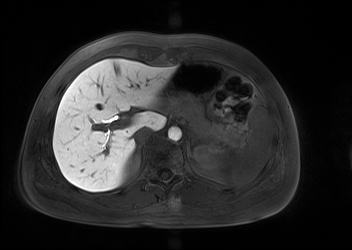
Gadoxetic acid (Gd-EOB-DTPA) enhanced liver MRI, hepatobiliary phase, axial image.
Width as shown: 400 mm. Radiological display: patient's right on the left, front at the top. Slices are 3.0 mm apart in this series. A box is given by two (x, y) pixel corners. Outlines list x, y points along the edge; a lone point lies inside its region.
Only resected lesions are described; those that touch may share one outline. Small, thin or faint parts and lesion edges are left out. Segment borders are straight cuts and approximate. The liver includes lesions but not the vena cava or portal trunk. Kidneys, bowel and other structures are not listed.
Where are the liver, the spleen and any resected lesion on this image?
The liver occupies outline (105, 59) (176, 68) (150, 103) (131, 105) (128, 110) (109, 119) (109, 129) (113, 131) (131, 127) (135, 124) (133, 117) (145, 111) (162, 115) (165, 122) (156, 130) (148, 126) (137, 128) (130, 135) (134, 145) (124, 163) (119, 184) (91, 191) (65, 177) (55, 156) (53, 137) (58, 108) (66, 90) (88, 67). Spleen: outline (259, 108) (266, 112) (268, 124) (270, 125) (270, 144) (268, 145) (266, 159) (248, 179) (234, 181) (232, 180) (232, 151) (243, 148) (247, 143) (249, 133) (251, 132) (252, 112).
No lesion that was later resected is cut by this slice.